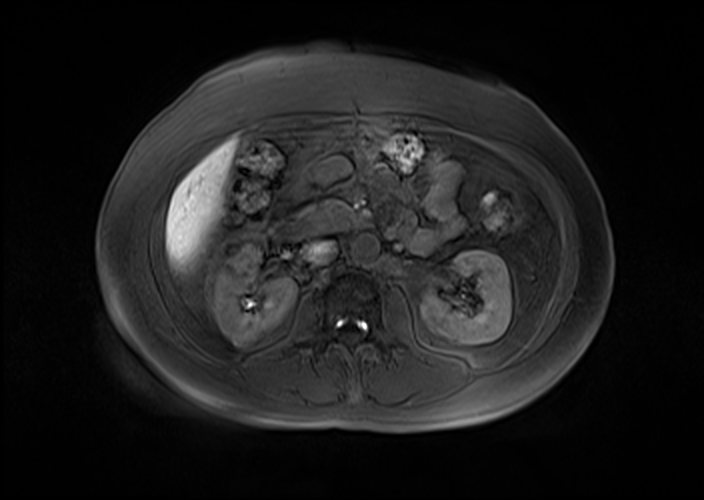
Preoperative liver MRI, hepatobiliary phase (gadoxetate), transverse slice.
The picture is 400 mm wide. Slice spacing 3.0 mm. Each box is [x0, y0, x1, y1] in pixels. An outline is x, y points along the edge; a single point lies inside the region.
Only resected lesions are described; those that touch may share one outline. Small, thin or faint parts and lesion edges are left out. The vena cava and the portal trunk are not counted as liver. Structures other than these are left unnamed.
{"liver": "outline 226,142 235,142 235,147 219,188 219,213 187,259 174,265 164,241 164,224 172,192 208,152", "right paraspinal muscle group (erector spinae)": "(298, 381)", "left paraspinal muscle group (erector spinae)": "(410, 378)"}